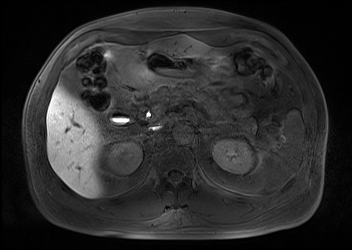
Liver MRI in the hepatobiliary phase after gadoxetic acid, axial slice.
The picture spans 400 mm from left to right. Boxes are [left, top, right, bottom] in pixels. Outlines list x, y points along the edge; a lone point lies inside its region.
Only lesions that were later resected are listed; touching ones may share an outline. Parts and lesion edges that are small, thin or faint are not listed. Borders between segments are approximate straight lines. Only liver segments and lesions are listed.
Segment V: (72, 132). Segment VI lies at (79, 174).
No resected lesion lies on this slice.